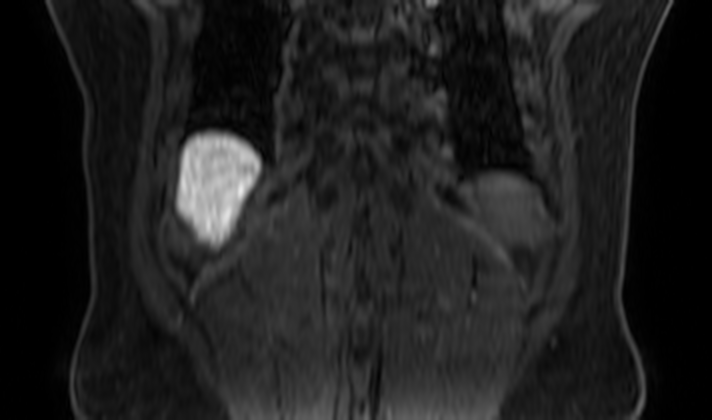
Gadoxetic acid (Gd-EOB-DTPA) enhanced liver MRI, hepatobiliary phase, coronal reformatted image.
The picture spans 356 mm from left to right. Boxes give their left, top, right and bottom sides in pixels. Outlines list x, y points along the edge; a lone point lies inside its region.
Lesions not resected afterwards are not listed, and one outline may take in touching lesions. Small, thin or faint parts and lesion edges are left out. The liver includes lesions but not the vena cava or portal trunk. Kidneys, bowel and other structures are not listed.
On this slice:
- Liver: left=178, top=136, right=259, bottom=239
- Spleen: left=484, top=184, right=533, bottom=235
No lesion that was later resected is cut by this slice.